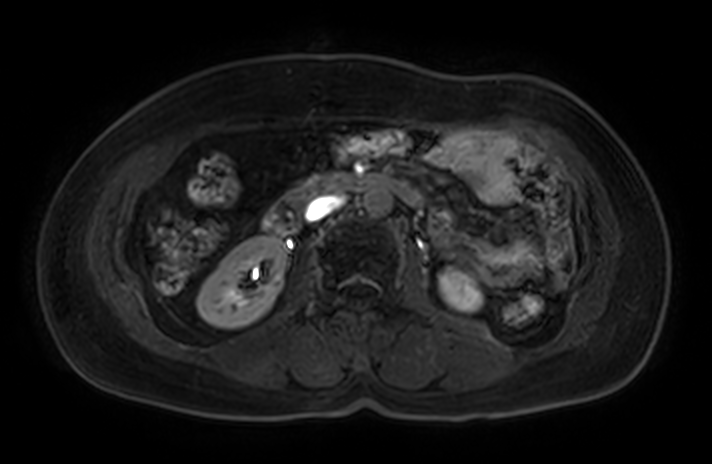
Gd-EOB-DTPA MRI, hepatobiliary phase, before liver resection, transverse slice.
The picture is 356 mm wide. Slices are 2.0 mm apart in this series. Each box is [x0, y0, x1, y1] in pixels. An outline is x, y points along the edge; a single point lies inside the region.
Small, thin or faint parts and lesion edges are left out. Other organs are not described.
The right paraspinal musculature occupies [212, 326, 355, 387]. Left paraspinal musculature: [378, 326, 513, 393].